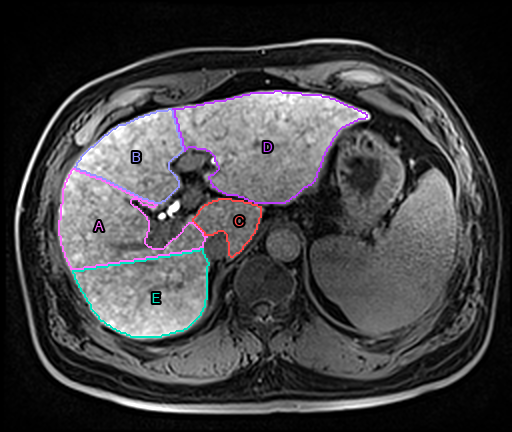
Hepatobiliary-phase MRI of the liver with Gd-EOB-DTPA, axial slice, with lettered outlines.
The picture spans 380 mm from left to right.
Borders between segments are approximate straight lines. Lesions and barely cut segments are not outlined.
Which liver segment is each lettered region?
A: Couinaud segment V
B: Couinaud segment IV
C: Couinaud segment I
D: Couinaud segment III
E: Couinaud segment VI